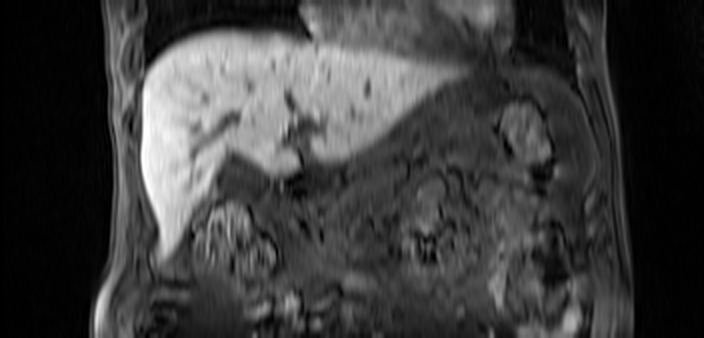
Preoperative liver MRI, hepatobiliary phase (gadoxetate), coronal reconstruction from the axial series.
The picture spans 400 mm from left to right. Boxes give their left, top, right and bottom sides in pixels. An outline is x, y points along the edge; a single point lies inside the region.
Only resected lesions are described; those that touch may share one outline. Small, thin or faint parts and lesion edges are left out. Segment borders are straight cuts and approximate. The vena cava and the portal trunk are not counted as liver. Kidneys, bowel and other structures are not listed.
Liver: outline (219, 26) (282, 32) (341, 53) (412, 53) (415, 63) (463, 72) (429, 89) (386, 136) (344, 163) (323, 163) (312, 151) (322, 115) (295, 115) (281, 133) (297, 154) (296, 168) (273, 173) (252, 157) (232, 157) (227, 147) (169, 257) (157, 258) (160, 228) (140, 162) (146, 70) (171, 42).
No resected lesion lies on this slice.